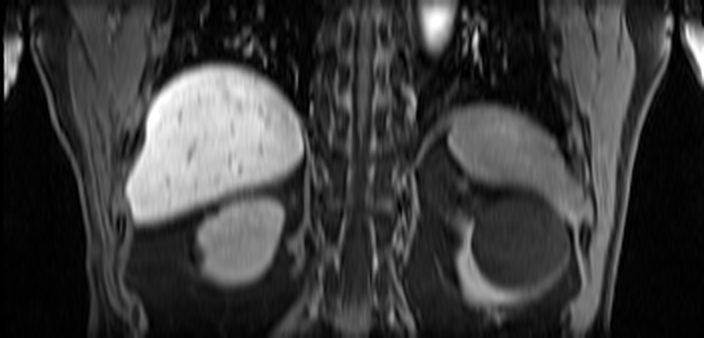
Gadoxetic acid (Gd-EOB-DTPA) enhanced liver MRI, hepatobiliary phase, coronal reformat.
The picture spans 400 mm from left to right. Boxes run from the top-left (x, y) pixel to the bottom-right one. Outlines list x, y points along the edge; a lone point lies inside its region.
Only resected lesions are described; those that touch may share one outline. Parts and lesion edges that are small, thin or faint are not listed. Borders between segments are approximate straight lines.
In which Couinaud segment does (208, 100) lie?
Couinaud segment VII.
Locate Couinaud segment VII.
Outline 193,69 234,69 237,74 252,74 255,79 264,79 291,107 299,131 146,131 144,122 148,120 154,101 173,79 190,74.
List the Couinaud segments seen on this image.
Couinaud segments VI and VII.
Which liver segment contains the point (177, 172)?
Couinaud segment VI.